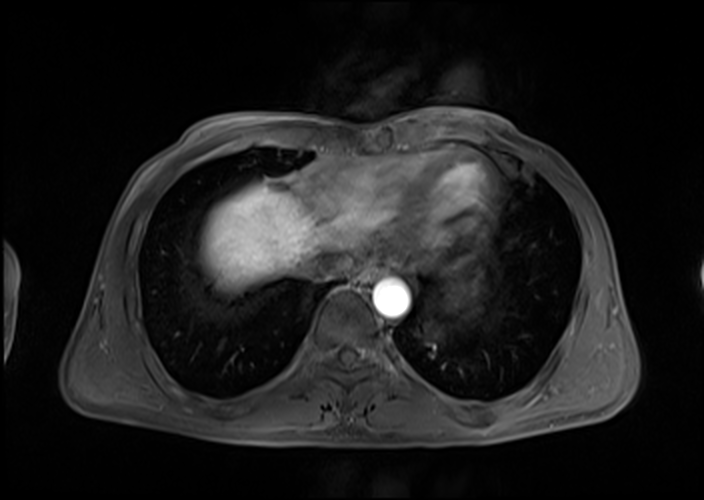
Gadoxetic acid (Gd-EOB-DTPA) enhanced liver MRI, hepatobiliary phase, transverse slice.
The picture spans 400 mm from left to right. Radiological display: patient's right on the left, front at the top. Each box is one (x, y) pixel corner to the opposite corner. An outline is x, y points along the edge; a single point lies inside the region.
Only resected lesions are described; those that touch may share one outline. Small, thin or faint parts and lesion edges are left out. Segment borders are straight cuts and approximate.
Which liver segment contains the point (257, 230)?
Segment VIII.
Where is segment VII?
Outline 208,262 227,266 234,270 241,270 242,272 249,272 250,274 257,274 257,277 241,285 230,283 223,277 218,277 218,274 210,267.
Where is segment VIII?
Outline 254,184 291,194 307,214 309,239 297,265 258,275 204,259 204,226 208,214 232,194.
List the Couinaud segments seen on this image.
Segments VII and VIII.